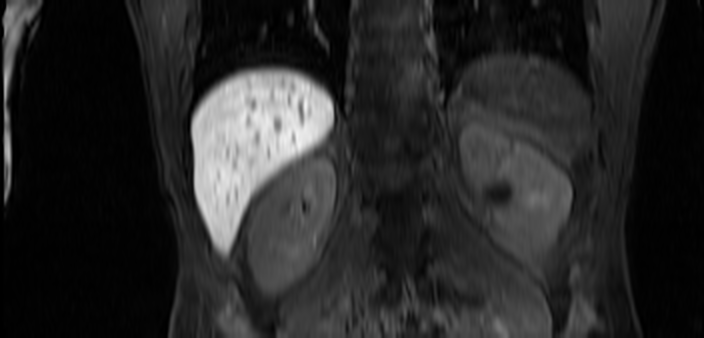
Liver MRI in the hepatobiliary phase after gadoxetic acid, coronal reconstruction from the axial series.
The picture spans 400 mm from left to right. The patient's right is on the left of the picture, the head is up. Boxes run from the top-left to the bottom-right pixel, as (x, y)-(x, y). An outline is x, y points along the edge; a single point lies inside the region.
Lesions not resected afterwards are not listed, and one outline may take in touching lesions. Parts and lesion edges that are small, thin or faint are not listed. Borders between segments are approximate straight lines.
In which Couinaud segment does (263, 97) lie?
Segment VII.
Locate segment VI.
Outline (192, 127) (327, 127) (327, 130) (314, 147) (309, 147) (301, 157) (293, 157) (290, 163) (285, 163) (270, 179) (264, 179) (257, 186) (243, 207) (231, 246) (220, 252) (210, 236) (208, 217) (204, 215) (194, 188).
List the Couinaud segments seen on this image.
Segments VI and VII.
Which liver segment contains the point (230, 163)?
Segment VI.